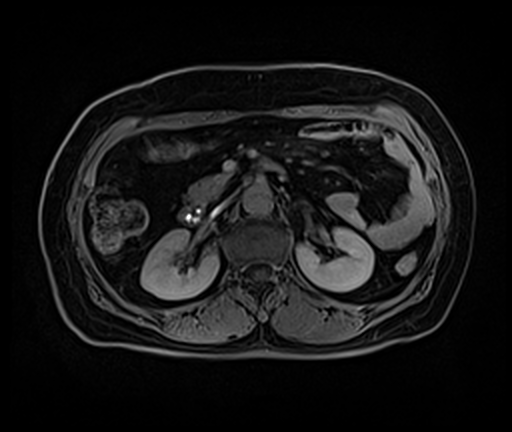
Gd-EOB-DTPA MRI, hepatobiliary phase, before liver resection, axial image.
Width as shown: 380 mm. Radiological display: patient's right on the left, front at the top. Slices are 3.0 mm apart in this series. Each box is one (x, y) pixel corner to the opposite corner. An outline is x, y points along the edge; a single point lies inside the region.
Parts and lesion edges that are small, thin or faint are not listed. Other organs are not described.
The right back muscle group (paraspinal) occupies outline 228,290 249,296 253,307 257,308 254,313 239,299 231,302 247,316 251,324 247,333 228,337 225,341 188,341 174,337 164,329 166,320 184,316 193,318 198,310 215,302. Left back muscle group (paraspinal): outline 288,286 293,286 328,316 361,316 361,325 353,333 331,341 304,341 280,333 272,323 276,308 270,307 266,311 264,302 272,294 277,296.